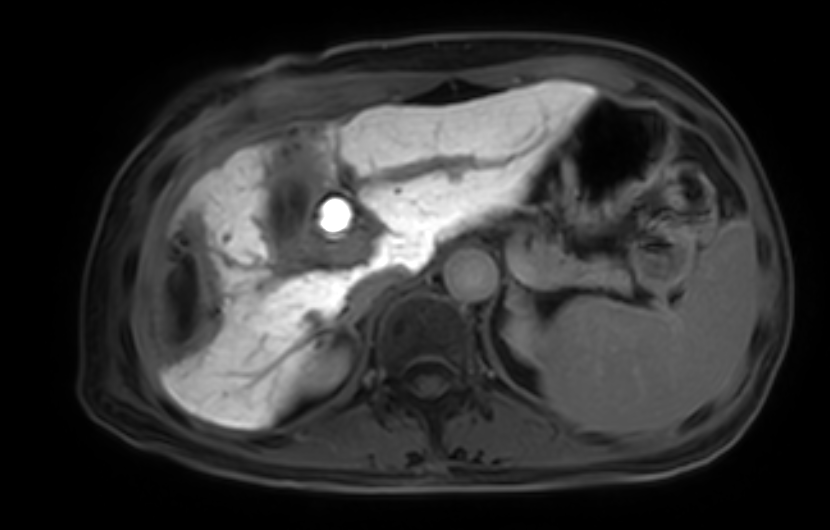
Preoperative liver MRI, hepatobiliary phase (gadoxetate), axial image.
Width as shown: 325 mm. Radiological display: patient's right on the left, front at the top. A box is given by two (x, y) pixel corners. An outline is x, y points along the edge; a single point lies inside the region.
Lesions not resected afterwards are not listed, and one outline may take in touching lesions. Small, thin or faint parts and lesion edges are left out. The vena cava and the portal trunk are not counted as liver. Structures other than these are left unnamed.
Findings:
- Liver: outline (554, 81) (591, 96) (516, 197) (437, 236) (421, 268) (357, 277) (324, 324) (310, 325) (293, 387) (266, 424) (220, 424) (169, 393) (152, 280) (206, 175) (243, 150) (263, 153) (257, 225) (271, 285) (355, 272) (390, 230) (367, 201) (374, 179) (340, 153) (341, 128) (380, 106) (445, 106)
- Spleen: (545, 219)-(760, 433)
- Lesion 1: (152, 205)-(225, 366); 65 mm across on this slice; darker than the surrounding parenchyma
- Lesion 2: (303, 308)-(324, 327); measuring 9 mm on this slice